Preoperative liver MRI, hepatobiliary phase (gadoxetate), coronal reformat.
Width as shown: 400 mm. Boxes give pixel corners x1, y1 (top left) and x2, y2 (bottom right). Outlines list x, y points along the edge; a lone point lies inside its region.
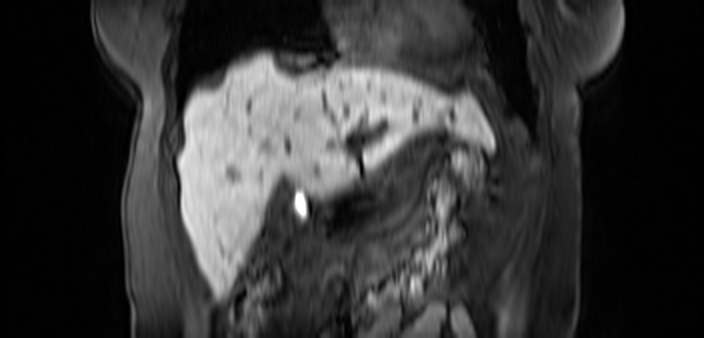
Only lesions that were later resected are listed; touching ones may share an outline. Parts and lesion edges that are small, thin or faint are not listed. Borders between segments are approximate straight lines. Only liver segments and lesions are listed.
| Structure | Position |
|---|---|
| S2 | (386, 107) |
| S3 | (374, 154) |
| S4 | (313, 125) |
| S5 | (222, 216) |
| S8 | (229, 128) |